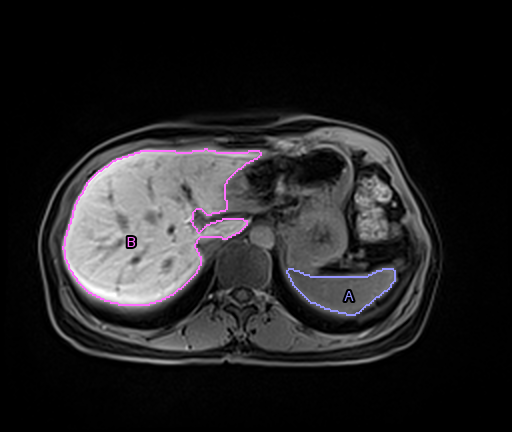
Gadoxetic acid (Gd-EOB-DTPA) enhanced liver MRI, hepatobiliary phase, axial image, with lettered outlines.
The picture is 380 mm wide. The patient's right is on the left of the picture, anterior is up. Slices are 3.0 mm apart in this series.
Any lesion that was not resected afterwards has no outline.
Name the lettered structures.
A: spleen
B: liver